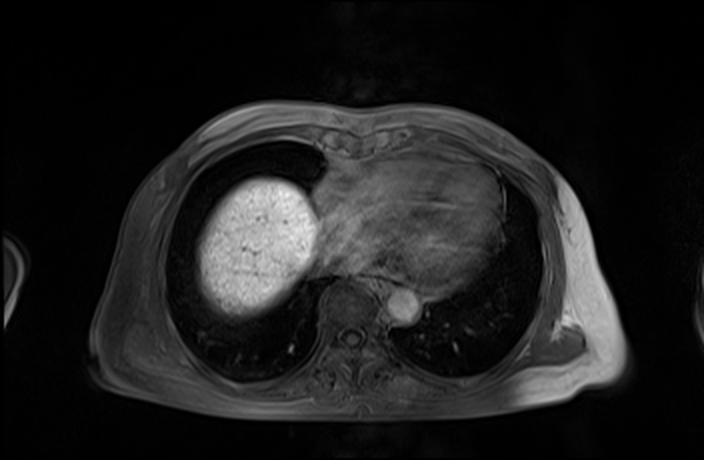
Gd-EOB-DTPA MRI, hepatobiliary phase, before liver resection, axial image.
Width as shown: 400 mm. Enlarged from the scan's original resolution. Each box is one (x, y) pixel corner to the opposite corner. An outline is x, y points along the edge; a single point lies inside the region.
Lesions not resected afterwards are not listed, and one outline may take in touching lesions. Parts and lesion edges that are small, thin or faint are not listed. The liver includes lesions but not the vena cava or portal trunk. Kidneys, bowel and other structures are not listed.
Liver: outline 256,178 289,182 307,198 313,212 315,241 301,273 281,293 263,305 234,309 224,305 208,287 202,269 202,246 228,196.
No resected lesion lies on this slice.